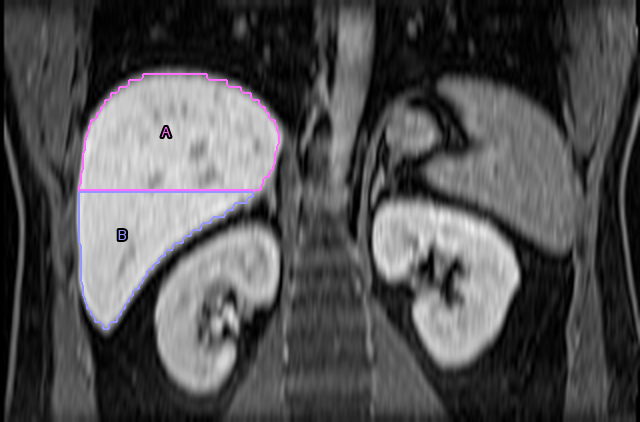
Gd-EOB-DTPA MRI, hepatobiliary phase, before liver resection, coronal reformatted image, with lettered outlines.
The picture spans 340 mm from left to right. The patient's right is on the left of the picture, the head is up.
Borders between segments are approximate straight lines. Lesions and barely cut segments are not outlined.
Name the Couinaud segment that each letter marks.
A: Couinaud segment VII
B: Couinaud segment VI